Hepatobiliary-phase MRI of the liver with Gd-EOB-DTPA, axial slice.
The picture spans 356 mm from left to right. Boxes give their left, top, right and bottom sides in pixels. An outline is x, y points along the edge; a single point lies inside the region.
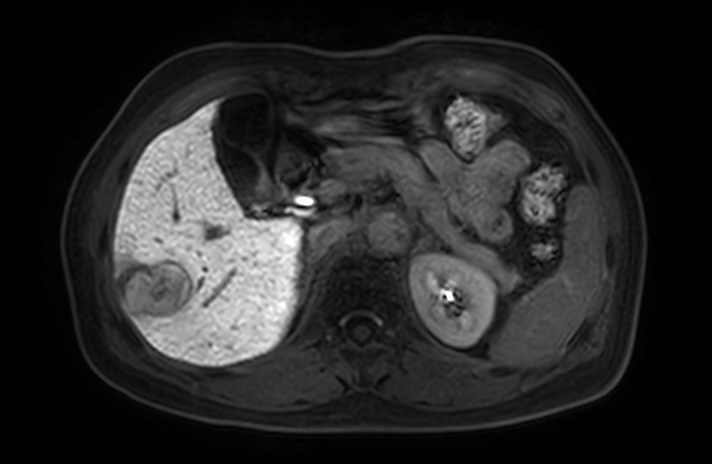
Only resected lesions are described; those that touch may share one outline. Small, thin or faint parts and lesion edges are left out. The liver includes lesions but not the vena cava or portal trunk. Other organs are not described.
Liver: left=116, top=104, right=299, bottom=365. The spleen is seen at outline (580, 188) (589, 190) (595, 200) (601, 230) (597, 281) (589, 307) (553, 351) (529, 363) (502, 363) (494, 357) (496, 336) (528, 290) (560, 271) (568, 200). Right paraspinal musculature: outline (310, 348) (322, 362) (347, 362) (357, 372) (353, 383) (343, 375) (335, 376) (341, 393) (329, 401) (294, 401) (291, 405) (238, 403) (214, 389) (214, 380) (239, 384) (248, 376) (297, 360). The left paraspinal musculature lies at left=372, top=352, right=523, bottom=403. The lesion lies at left=116, top=260, right=193, bottom=315, measuring 39 mm on this slice, darker than the surrounding parenchyma.